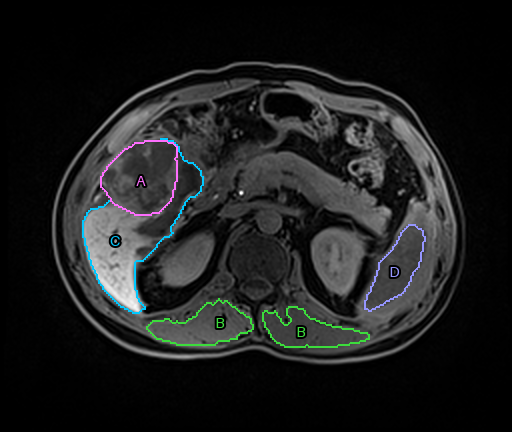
Hepatobiliary-phase MRI of the liver with Gd-EOB-DTPA, axial image, with regions outlined and lettered.
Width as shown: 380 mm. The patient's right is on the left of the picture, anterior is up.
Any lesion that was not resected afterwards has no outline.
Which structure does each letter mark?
A: focal liver lesion (later resected)
B: paraspinal muscle group (erector spinae)
C: liver
D: spleen